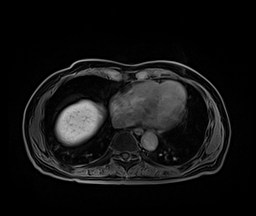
Liver MRI in the hepatobiliary phase after gadoxetic acid: 6 axial slices through the liver, ordered from head to feet.
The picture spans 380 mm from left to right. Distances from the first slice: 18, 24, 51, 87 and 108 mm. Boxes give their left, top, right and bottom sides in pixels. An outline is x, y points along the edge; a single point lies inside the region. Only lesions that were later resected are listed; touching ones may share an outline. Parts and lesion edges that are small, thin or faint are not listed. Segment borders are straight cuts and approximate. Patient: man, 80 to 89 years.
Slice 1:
Shows segments VII and VIII.
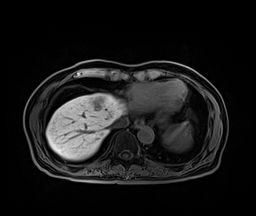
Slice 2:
Shows segments II, IV, VII and VIII. Liver lesion at left=88, top=96, right=106, bottom=111, lying in segment IV, measuring 28 mm on this slice, darker than the surrounding parenchyma.
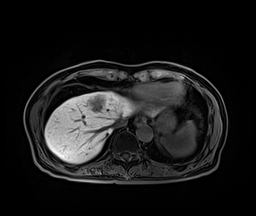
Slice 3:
Shows segments II, IV, VII and VIII. Liver lesion at left=86, top=94, right=105, bottom=112, located in segment IV, partly also segment VIII, longest diameter 33 mm here, hypointense relative to the liver.
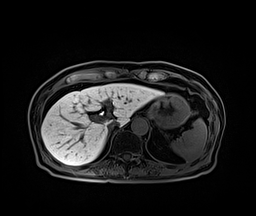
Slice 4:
Shows segments I, III, IV, V and VI.
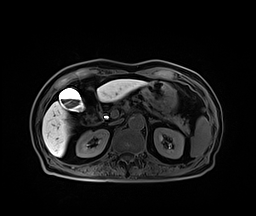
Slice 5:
Shows segments III, V and VI.
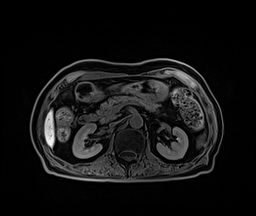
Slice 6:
Shows the liver.
Overall: liver lesion in segment IV, up to 33 mm across; later resected. Pathology result on record: hepatocellular carcinoma.